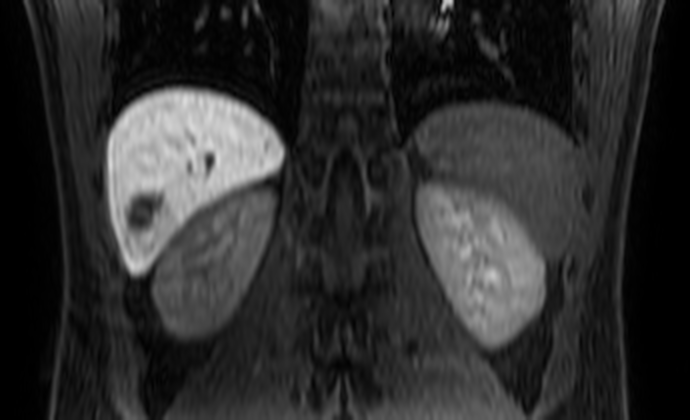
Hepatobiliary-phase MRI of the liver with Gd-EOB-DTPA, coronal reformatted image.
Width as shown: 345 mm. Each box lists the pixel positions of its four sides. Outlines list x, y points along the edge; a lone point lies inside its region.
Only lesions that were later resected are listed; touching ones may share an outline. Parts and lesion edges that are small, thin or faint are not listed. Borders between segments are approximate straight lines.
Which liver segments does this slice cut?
Segments VI and VII.
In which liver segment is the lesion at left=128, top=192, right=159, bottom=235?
Segment VI.
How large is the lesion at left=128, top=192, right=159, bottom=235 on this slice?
About 24 mm.
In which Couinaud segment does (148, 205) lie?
Segment VI.
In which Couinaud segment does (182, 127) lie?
Segment VII.
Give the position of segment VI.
Outline (108, 168) (275, 170) (197, 207) (142, 271) (131, 271) (112, 222).